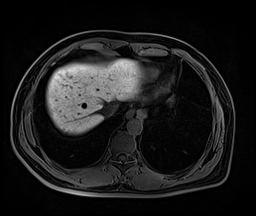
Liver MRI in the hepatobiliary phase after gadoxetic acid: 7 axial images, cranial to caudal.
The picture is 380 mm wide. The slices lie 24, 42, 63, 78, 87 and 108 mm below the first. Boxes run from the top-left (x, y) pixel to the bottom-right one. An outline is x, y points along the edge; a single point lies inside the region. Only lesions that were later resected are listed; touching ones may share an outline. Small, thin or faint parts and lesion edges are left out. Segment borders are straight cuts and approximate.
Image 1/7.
Shows segments II, IV, VII and VIII.
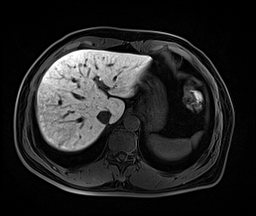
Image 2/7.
Shows segments I, II, IV, VII and VIII.
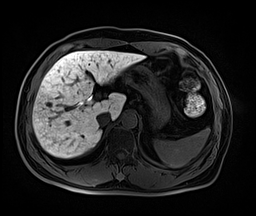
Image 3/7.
Shows segments I, III, IV, VII and VIII.
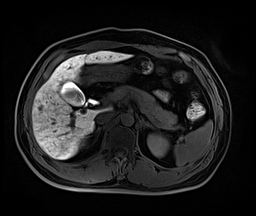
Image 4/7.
Shows segments III, IV, V and VI. Liver lesion at (38, 104) to (43, 110), lying in segment V, longest diameter 11 mm here, darker than the surrounding parenchyma.
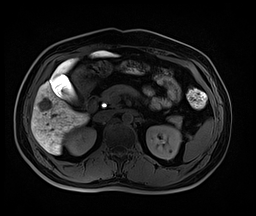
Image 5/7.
Shows segments III, IV, V and VI. Liver lesion at (37, 97) to (51, 111), in segment V, measuring 24 mm on this slice, hypointense to the surrounding liver.
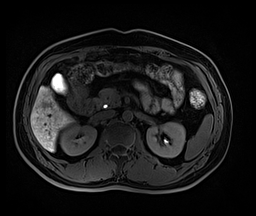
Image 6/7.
Shows segments V and VI. Liver lesion at (41, 101) to (52, 107), in segment V, measuring 18 mm on this slice, hypointense to the surrounding liver.
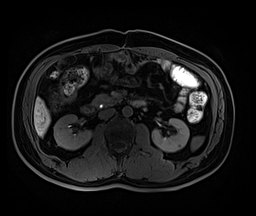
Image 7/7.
Shows the liver.
Impression: liver lesion in segment V, up to 24 mm across; later resected.